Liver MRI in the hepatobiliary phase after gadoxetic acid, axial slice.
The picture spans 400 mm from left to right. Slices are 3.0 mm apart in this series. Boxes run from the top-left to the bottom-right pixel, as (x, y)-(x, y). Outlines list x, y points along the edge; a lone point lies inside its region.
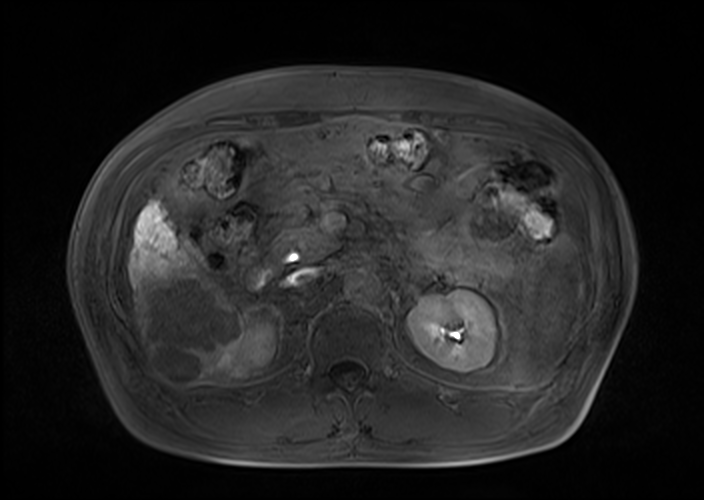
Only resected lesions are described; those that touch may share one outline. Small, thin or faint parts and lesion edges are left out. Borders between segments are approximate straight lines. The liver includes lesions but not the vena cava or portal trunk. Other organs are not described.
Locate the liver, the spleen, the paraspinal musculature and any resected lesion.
Liver: (128, 200)-(243, 383). The spleen is seen at (536, 280)-(569, 355). The right paraspinal musculature is seen at (284, 415). The left paraspinal musculature lies at (409, 415). The liver lesion lies at (138, 276)-(243, 383), in segment VI, 63 mm across on this slice, darker than the surrounding parenchyma.